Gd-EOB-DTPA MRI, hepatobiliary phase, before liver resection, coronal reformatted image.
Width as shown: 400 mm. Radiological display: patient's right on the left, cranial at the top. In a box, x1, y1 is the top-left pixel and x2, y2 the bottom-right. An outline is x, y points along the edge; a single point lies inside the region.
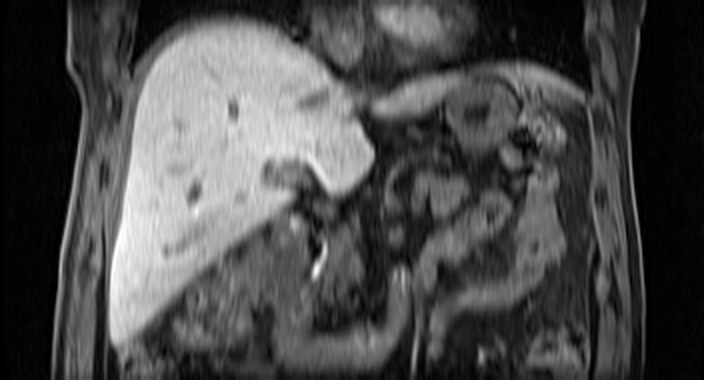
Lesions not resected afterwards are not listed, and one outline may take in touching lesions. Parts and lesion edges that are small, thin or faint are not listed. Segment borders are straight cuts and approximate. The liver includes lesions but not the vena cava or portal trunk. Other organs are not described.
{"liver": "outline 201,21 260,21 283,42 308,53 325,69 331,83 351,96 351,109 369,138 373,156 361,183 338,200 328,199 306,157 269,157 263,172 276,174 283,180 279,188 289,191 281,209 217,252 137,331 124,342 115,342 110,331 110,281 124,215 138,101 164,48 and outline 405,79 464,79 465,83 457,83 454,89 445,89 439,98 433,99 424,110 403,110 400,115 377,115 374,109 376,101 386,100 389,95 394,95 402,88"}
This slice passes through no resected lesion.